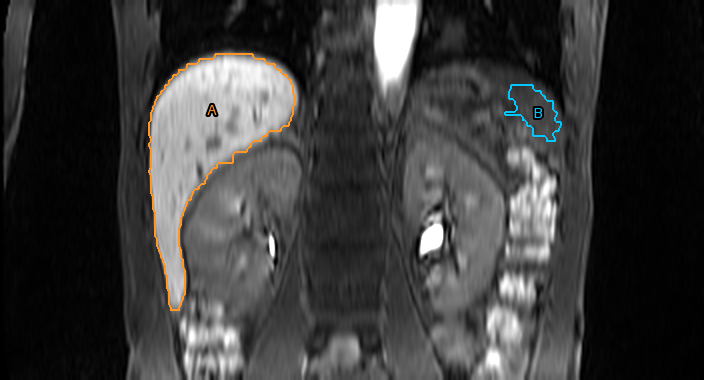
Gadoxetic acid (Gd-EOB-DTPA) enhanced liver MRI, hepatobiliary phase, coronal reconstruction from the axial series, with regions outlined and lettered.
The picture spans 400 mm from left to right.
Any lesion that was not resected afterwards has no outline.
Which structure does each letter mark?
A: liver
B: spleen